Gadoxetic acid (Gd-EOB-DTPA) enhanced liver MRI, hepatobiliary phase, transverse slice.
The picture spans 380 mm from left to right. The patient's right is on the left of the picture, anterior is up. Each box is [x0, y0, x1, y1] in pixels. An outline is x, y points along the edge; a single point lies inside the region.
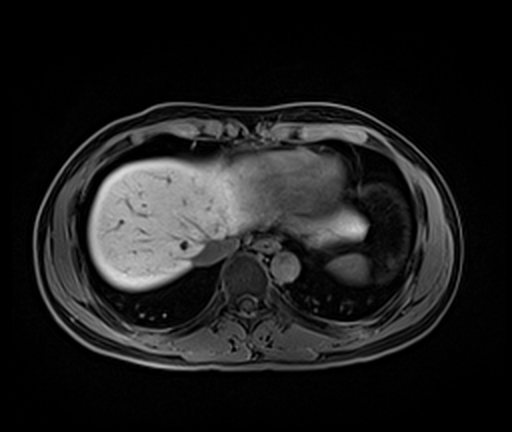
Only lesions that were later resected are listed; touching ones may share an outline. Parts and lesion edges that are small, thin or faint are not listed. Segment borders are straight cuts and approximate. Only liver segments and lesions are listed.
Couinaud segment II lies at (244, 208) and (344, 225). Couinaud segment IV: (198, 193). Couinaud segment VII lies at (135, 270). Couinaud segment VIII is seen at (126, 217).
No lesion that was later resected is cut by this slice.